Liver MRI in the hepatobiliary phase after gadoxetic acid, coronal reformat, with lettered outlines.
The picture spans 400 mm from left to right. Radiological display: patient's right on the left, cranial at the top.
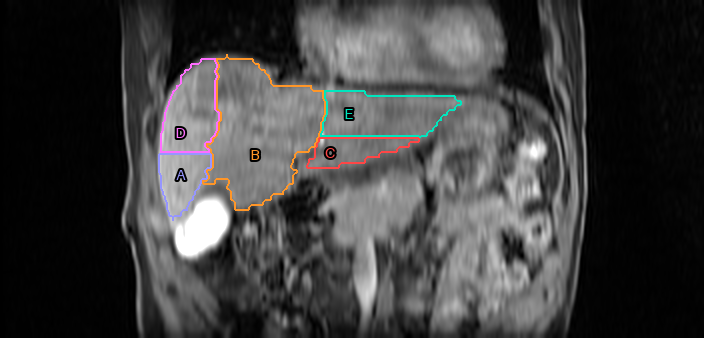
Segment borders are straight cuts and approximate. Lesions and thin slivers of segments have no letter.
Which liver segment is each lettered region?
A: segment 5
B: segment 4
C: segment 3
D: segment 8
E: segment 2